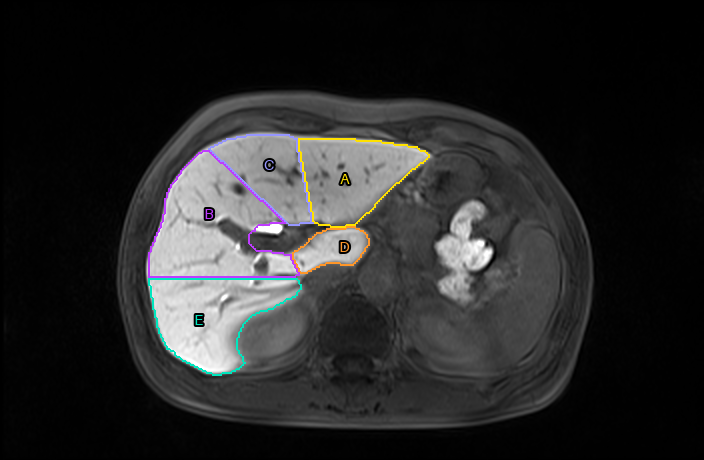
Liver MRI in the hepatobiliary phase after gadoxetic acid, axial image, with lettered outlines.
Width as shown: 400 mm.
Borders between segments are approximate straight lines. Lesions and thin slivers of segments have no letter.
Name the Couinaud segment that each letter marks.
A: Couinaud segment III
B: Couinaud segment VIII
C: Couinaud segment IV
D: Couinaud segment I
E: Couinaud segment VII